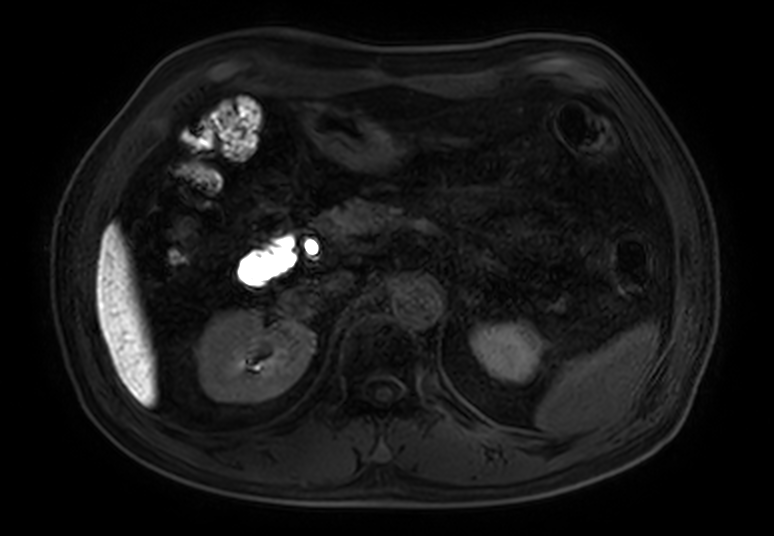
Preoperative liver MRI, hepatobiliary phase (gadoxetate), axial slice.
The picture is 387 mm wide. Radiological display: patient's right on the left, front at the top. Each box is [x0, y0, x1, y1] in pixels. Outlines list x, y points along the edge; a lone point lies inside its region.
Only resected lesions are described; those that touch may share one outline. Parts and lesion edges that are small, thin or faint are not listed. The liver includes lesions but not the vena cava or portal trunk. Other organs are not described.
The liver occupies outline 112,224 119,224 123,234 125,295 133,308 149,364 149,397 145,403 138,403 114,373 98,321 98,264 104,234. The spleen occupies outline 646,322 657,322 661,337 625,405 613,417 602,419 589,429 542,429 536,419 536,408 558,381 560,372 569,370 576,360 601,352. Right paraspinal muscle group: outline 320,406 335,406 353,418 354,424 361,420 375,430 371,451 365,455 356,451 355,469 345,477 325,481 262,479 212,459 214,448 225,452 275,436. Left paraspinal muscle group: outline 428,404 437,404 466,430 487,434 526,456 539,456 543,460 541,467 515,479 446,479 404,463 400,450 388,439 390,424 394,418 405,422.
No lesion that was later resected is cut by this slice.